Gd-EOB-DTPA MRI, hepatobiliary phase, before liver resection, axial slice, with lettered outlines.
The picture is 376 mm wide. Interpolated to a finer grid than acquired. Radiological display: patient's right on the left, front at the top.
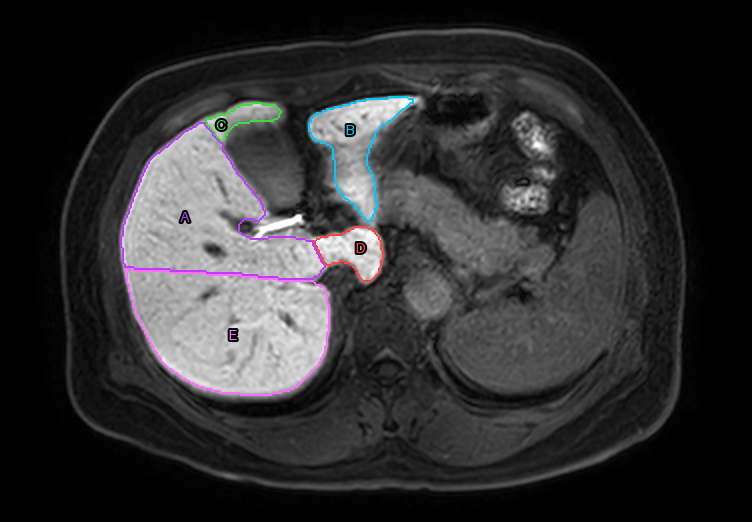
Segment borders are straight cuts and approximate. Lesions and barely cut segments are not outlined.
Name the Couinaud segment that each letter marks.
A: segment V (right anterior section, inferior)
B: segment III (left lateral section, inferior)
C: segment IV (left medial section)
D: segment I (caudate lobe)
E: segment VI (right posterior section, inferior)